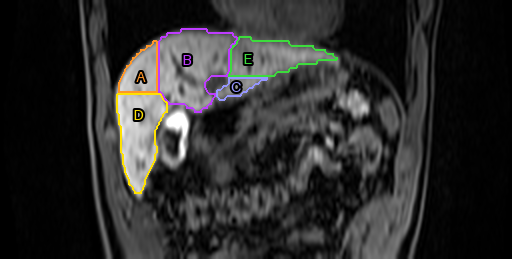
Preoperative liver MRI, hepatobiliary phase (gadoxetate), coronal reformat, with lettered outlines.
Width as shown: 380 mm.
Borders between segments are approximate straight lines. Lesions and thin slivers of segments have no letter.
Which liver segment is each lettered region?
A: segment VIII
B: segment IV
C: segment III
D: segment V
E: segment II